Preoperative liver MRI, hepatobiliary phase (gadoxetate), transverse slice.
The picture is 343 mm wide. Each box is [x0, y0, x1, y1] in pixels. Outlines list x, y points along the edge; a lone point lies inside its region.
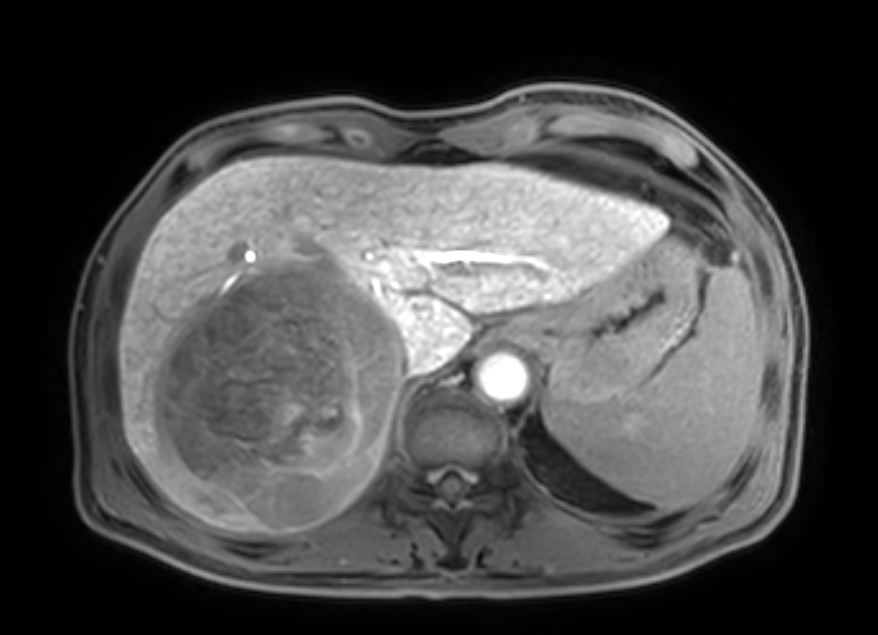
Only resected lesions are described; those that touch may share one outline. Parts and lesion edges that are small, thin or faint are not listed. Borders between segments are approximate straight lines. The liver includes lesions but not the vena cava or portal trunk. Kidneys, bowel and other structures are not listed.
Liver: outline 246,158 320,159 351,166 450,166 495,158 646,201 663,211 671,225 603,275 558,297 463,310 470,332 446,363 432,373 419,373 407,360 402,398 375,478 340,515 288,530 217,524 168,502 138,463 124,417 121,320 136,259 159,215 193,182. The spleen is seen at outline 720,272 742,276 754,318 759,374 747,425 724,470 701,492 684,500 639,499 573,457 550,430 550,411 599,415 638,407 650,380 693,340 708,283. The liver lesion occupies outline 320,256 335,259 361,294 397,324 407,366 364,490 331,519 266,529 226,508 173,461 160,427 161,368 176,330 206,299 258,270, located in segment VII, extending into segment VIII, longest diameter 110 mm here.